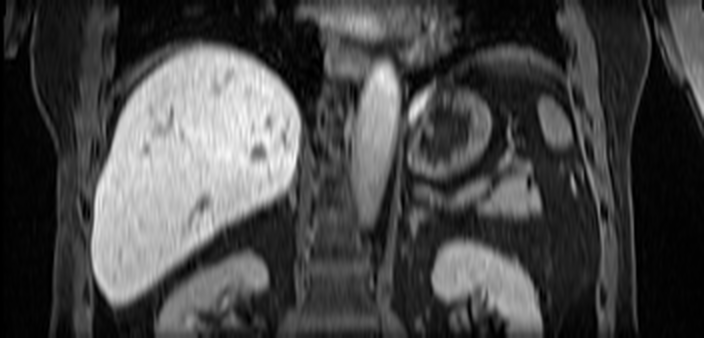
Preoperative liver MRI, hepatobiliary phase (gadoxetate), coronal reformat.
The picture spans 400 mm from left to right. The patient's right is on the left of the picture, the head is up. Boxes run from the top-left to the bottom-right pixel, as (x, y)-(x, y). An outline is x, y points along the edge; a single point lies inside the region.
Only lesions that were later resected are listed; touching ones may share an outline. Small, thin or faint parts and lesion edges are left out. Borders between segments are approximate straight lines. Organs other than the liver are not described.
Segment II is seen at outline (421, 90) (430, 90) (431, 91) (425, 109) (421, 110) (419, 112) (418, 116) (410, 115) (410, 112) (412, 109) (410, 101) (414, 98) (415, 95) (418, 95). Segment VI is seen at outline (115, 137) (301, 137) (301, 141) (285, 194) (268, 205) (259, 205) (250, 216) (227, 221) (200, 247) (193, 247) (188, 258) (157, 279) (151, 289) (126, 305) (111, 305) (94, 278) (90, 239) (96, 186). Segment VII: outline (143, 79) (282, 79) (287, 93) (299, 107) (301, 136) (116, 136) (126, 101) and outline (191, 42) (218, 42) (221, 48) (235, 48) (237, 53) (246, 53) (257, 62) (168, 62) (178, 48) (188, 48). Segment VIII: outline (163, 63) (262, 63) (277, 78) (148, 78).
No lesion that was later resected is cut by this slice.